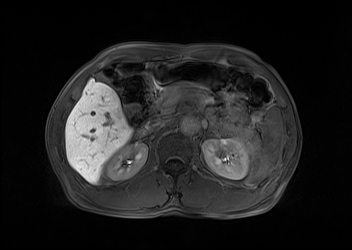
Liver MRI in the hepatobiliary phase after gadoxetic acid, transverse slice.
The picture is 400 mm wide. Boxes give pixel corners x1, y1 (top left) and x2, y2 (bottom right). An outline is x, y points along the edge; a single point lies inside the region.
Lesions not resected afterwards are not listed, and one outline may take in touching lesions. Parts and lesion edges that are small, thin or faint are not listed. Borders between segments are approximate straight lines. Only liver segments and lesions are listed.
{"segment 5": "(99, 108)", "segment 6": "(86, 151)"}
This slice passes through no resected lesion.